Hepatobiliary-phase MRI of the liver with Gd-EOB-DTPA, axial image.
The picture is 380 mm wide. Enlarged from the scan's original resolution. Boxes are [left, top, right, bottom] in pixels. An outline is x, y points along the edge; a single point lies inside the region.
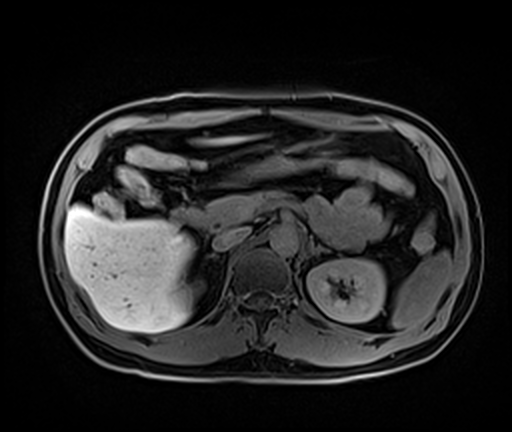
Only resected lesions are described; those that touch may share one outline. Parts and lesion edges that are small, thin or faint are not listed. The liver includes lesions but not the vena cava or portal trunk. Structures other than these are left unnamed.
Located structures:
- Liver: [66, 204, 193, 333]
- Spleen: [394, 254, 449, 327]
- Right paraspinal muscle group: outline 228,314 233,316 233,325 240,330 246,318 255,326 257,339 247,342 249,351 220,355 207,363 188,363 170,359 150,347 177,342 204,328 211,328
- Left paraspinal muscle group: outline 290,316 303,322 324,338 355,340 362,346 375,348 375,351 363,357 343,361 286,359 276,355 276,344 266,345 264,332 270,322 278,328 283,328 290,323